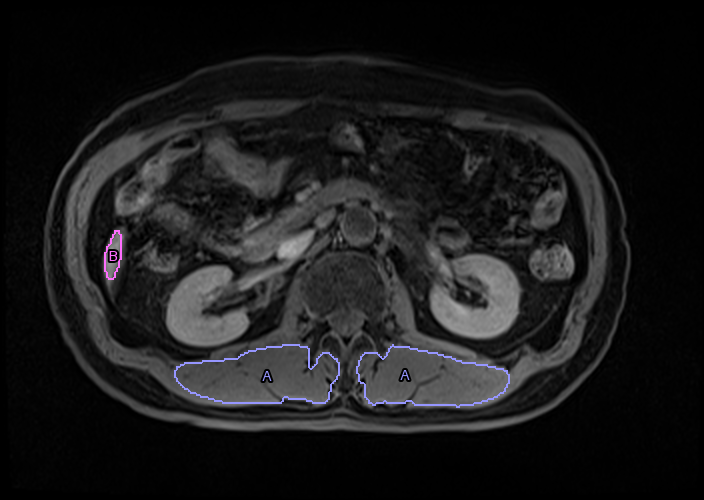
Hepatobiliary-phase MRI of the liver with Gd-EOB-DTPA, axial image, with lettered outlines.
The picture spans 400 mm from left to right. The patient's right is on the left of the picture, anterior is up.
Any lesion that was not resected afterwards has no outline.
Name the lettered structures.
A: back muscle group (paraspinal)
B: liver